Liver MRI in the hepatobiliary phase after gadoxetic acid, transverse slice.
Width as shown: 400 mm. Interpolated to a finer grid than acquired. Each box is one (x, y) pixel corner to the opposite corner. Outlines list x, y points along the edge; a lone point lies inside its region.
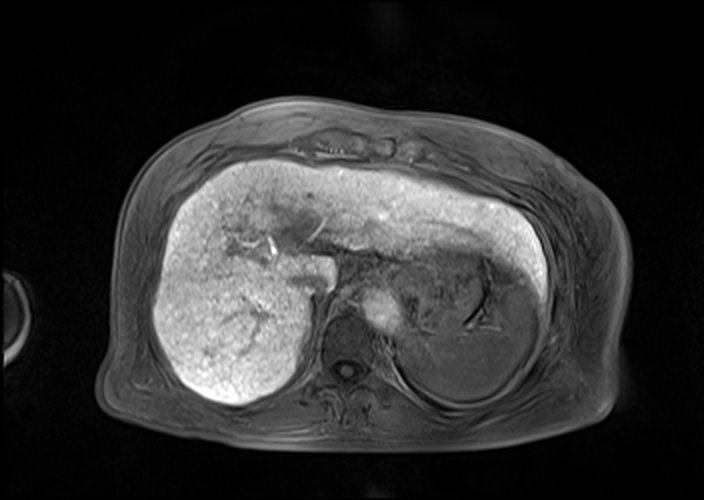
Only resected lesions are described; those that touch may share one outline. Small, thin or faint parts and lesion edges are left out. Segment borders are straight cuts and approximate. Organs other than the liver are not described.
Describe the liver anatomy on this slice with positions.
Segment I (caudate lobe): (302, 254) to (337, 289). Segment II (left lateral section, superior) occupies outline 306,168 397,172 513,204 535,228 543,248 547,266 543,295 538,293 521,261 499,245 479,237 458,237 439,245 396,249 395,253 384,253 383,249 354,249 329,239 316,241. Segment IV (left medial section) lies at outline 246,160 287,160 288,164 305,168 315,228 315,243 309,246 309,255 192,195 220,170 245,164. Segment VII (right posterior section, superior) occupies outline 294,278 301,278 309,300 309,323 297,365 277,389 247,401 222,401 194,391 178,377 166,359 160,338 156,337 152,310. Segment VIII (right anterior section, superior) occupies outline 188,194 303,254 303,277 152,309 166,238 176,212.